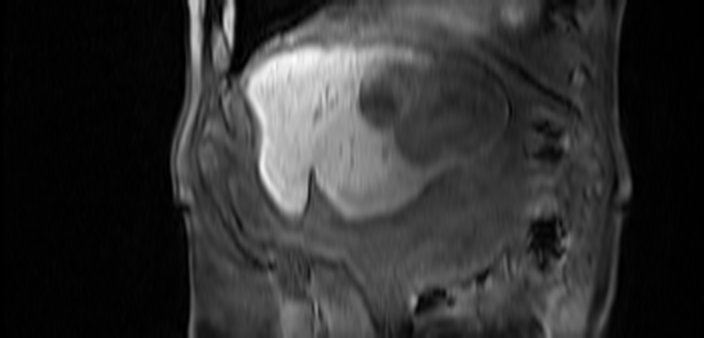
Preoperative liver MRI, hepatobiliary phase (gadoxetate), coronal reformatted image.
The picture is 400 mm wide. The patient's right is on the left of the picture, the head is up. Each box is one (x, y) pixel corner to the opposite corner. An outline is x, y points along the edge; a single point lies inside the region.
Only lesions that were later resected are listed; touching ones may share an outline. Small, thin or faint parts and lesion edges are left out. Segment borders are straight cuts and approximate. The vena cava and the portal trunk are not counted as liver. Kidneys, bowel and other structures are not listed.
{"liver": "(248, 42) to (511, 221)", "hepatic lesion": "(356, 58) to (509, 168); in Couinaud segment II with extension into Couinaud segment III; 88 mm across on this slice; darker than the surrounding parenchyma"}